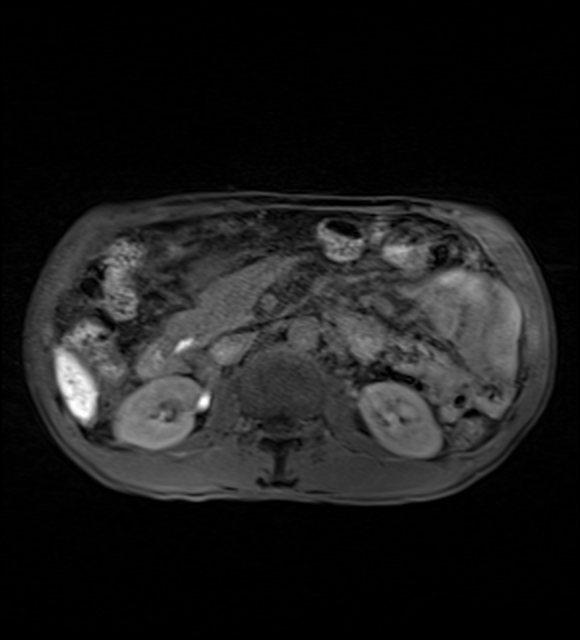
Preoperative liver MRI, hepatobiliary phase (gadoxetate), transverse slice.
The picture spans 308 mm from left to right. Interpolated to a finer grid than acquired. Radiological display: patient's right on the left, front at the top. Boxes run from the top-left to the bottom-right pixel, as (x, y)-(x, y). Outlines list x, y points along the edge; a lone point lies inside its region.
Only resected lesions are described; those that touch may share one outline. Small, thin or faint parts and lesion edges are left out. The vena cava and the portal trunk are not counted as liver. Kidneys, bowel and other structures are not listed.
{"liver": "(56, 352)-(95, 419)", "right paraspinal muscle group": "(226, 464)", "left paraspinal muscle group": "(337, 471)"}